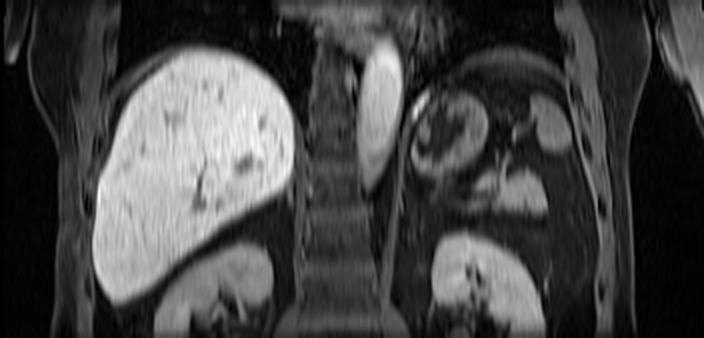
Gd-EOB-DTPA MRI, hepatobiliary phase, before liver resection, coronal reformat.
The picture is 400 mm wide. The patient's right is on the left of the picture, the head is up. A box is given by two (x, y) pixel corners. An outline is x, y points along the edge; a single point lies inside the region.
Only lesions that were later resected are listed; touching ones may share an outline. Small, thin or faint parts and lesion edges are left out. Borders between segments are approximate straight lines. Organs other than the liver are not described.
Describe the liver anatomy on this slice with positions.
S6 lies at outline (115, 137) (294, 137) (293, 167) (281, 194) (273, 194) (262, 205) (251, 205) (242, 216) (232, 216) (198, 247) (189, 247) (185, 257) (151, 289) (124, 305) (115, 305) (106, 299) (92, 262) (98, 180). S7 occupies outline (190, 48) (217, 48) (219, 53) (234, 53) (237, 58) (246, 58) (253, 69) (260, 69) (273, 85) (279, 85) (285, 104) (293, 112) (293, 136) (116, 136) (120, 117) (134, 91) (171, 58) (188, 53).
No resected lesion lies on this slice.